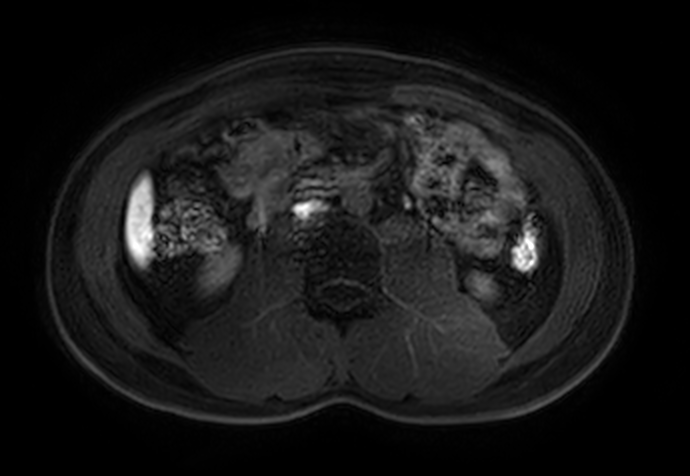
Liver MRI in the hepatobiliary phase after gadoxetic acid, axial image.
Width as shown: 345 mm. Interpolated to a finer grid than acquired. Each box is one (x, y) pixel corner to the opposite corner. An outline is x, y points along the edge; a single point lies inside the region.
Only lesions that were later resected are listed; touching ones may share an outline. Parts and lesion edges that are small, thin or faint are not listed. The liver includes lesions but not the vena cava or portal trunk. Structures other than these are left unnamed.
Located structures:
- Liver: (128, 180) to (151, 261)
- Right paraspinal muscle group: (192, 314) to (333, 399)
- Left paraspinal muscle group: (350, 314) to (499, 399)